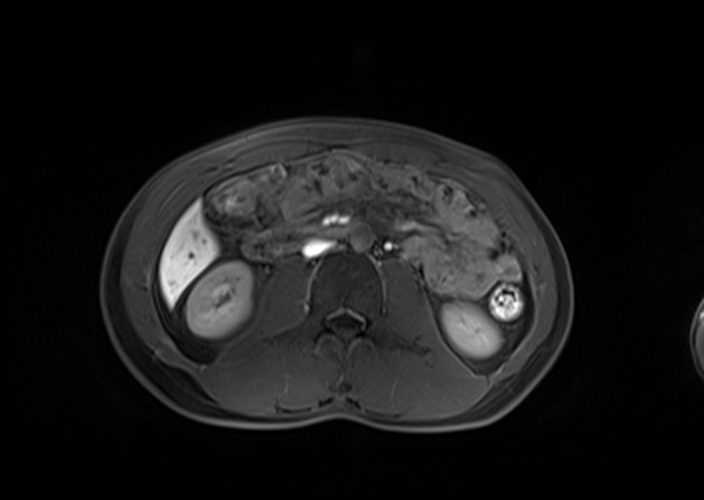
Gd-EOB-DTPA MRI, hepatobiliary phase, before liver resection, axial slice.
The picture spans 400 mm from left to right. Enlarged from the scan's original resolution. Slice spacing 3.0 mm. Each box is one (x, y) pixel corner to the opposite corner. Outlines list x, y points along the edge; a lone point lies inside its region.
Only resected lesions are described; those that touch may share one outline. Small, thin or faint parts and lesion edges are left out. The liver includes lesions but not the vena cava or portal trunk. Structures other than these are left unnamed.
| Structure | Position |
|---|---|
| liver | outline 198,198 203,198 201,217 217,242 219,255 193,278 179,301 168,311 160,295 158,275 162,248 172,226 |
| right back muscle group (paraspinal) | outline 274,344 299,348 308,358 327,358 335,376 331,395 309,407 266,409 228,401 206,383 206,366 236,356 253,356 269,350 |
| left back muscle group (paraspinal) | outline 394,354 415,358 426,368 473,376 474,380 483,382 483,387 469,403 441,413 404,415 364,409 352,395 352,370 356,362 362,358 377,358 385,364 |